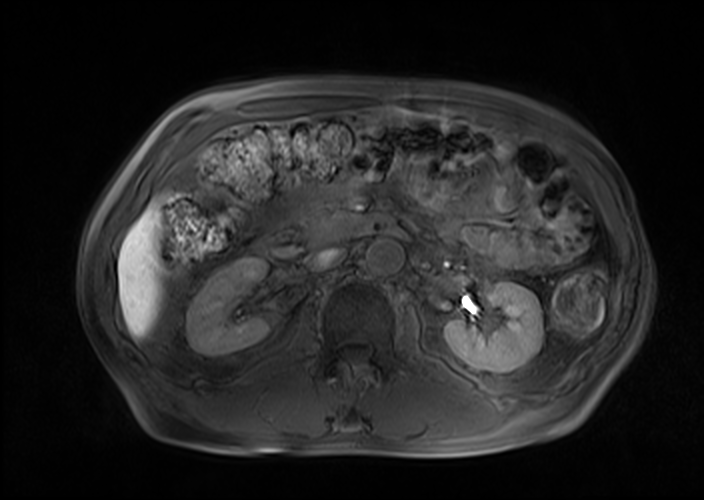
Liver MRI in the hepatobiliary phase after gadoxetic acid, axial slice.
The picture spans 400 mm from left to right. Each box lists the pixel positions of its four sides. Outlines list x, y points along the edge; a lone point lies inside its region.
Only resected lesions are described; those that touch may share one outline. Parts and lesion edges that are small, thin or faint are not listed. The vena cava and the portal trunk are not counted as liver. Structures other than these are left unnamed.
{"liver": "left=118, top=208, right=159, bottom=335", "right paraspinal muscle group (erector spinae)": "(295, 402)", "left paraspinal muscle group (erector spinae)": "left=362, top=374, right=497, bottom=439"}